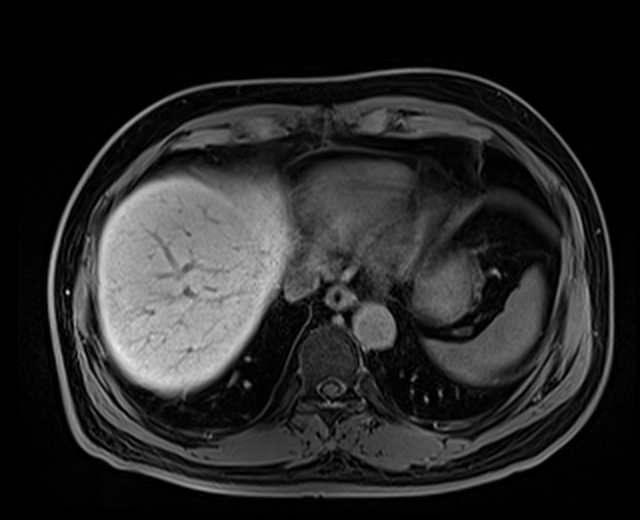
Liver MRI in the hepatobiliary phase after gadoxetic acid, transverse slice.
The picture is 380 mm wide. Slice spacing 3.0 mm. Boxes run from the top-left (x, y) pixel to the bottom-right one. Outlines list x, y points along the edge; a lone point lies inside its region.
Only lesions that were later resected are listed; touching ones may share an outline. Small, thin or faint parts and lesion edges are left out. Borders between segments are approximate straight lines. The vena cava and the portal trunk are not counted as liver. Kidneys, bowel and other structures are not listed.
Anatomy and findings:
- Liver: outline 170,176 189,176 204,184 247,182 273,188 281,202 287,238 281,271 241,347 213,377 179,391 148,387 124,371 106,337 98,299 100,246 108,220 136,190
- Spleen: outline 532,268 541,274 543,280 543,301 535,341 515,361 494,369 481,379 468,379 444,367 422,338 446,344 475,342 504,309 510,292 520,287 524,274
No lesion that was later resected is cut by this slice.